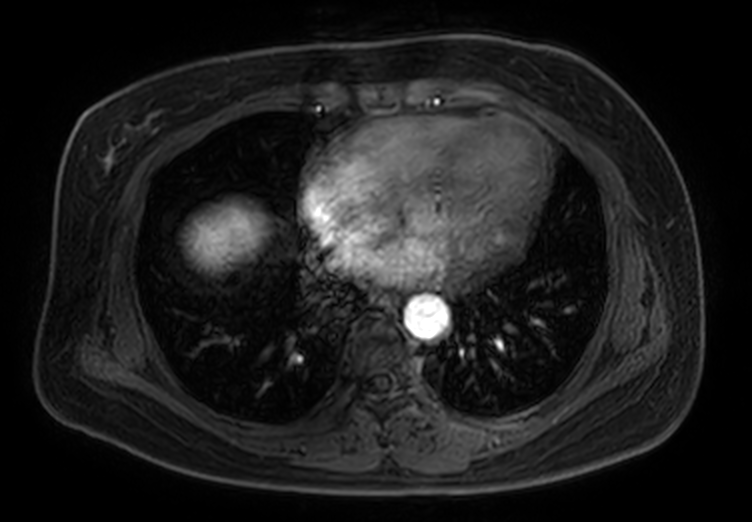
Gd-EOB-DTPA MRI, hepatobiliary phase, before liver resection: 9 axial slices through the liver, ordered from head to feet.
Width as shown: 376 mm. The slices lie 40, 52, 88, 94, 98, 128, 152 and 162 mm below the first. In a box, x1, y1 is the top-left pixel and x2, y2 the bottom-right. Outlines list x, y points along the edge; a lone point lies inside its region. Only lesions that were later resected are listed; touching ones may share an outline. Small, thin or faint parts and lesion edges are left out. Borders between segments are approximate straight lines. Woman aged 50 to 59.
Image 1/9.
Cuts segment 8.
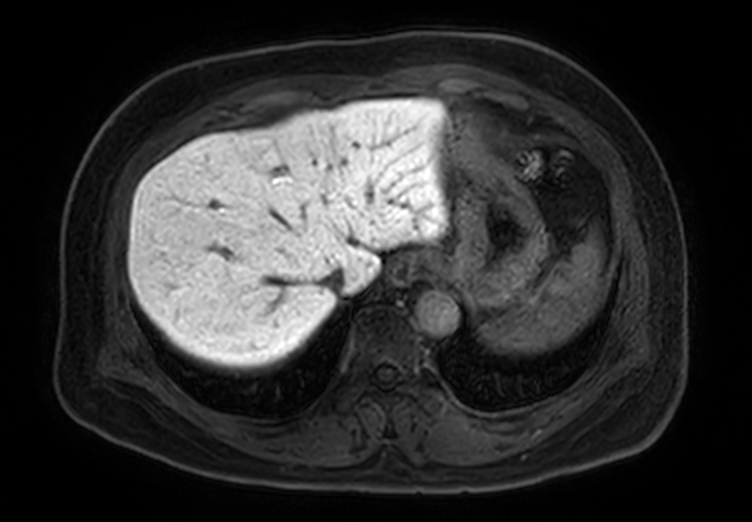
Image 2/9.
Cuts segments 1, 2, 4, 7 and 8.
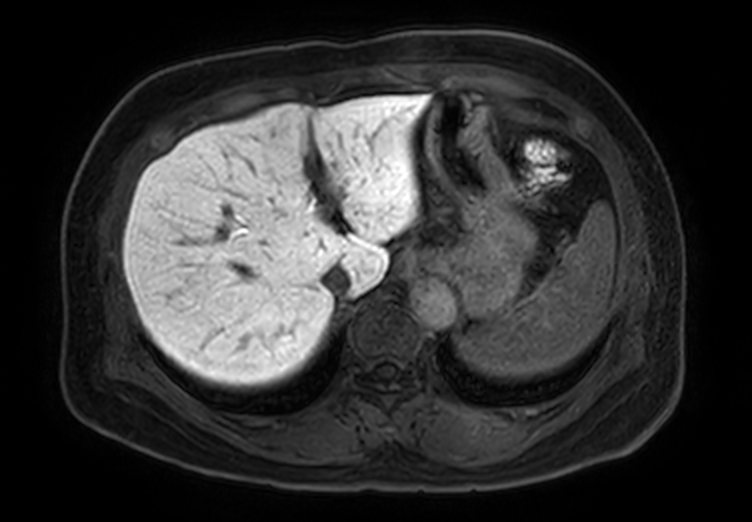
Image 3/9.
Cuts segments 1, 3, 4, 7 and 8.
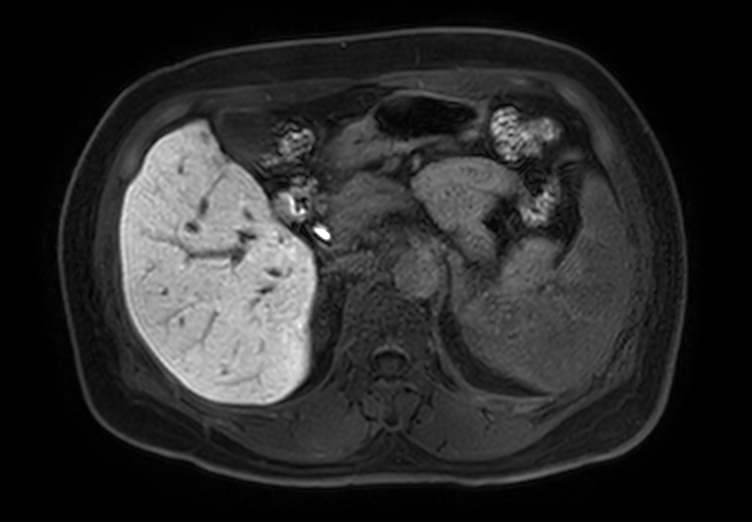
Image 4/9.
Cuts segments 5 and 6.
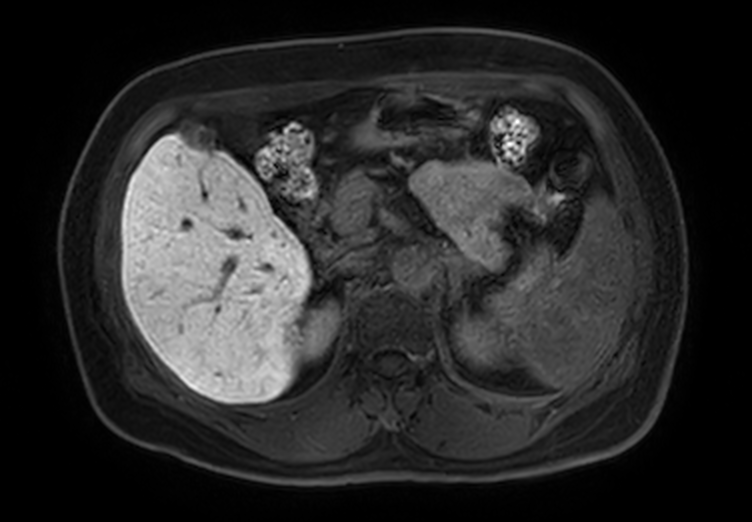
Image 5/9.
Cuts segments 5 and 6. Lesion at x1=180 y1=120 x2=223 y2=151, in segment 5, longest diameter 24 mm here, hypointense to the surrounding liver.
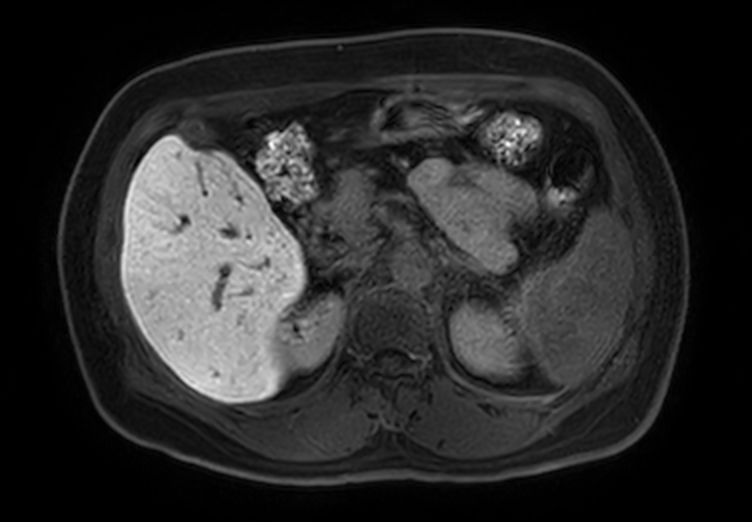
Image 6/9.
Cuts segments 5 and 6. Lesion at x1=178 y1=120 x2=215 y2=151, in segment 5, longest diameter 20 mm here, hypointense relative to the liver.
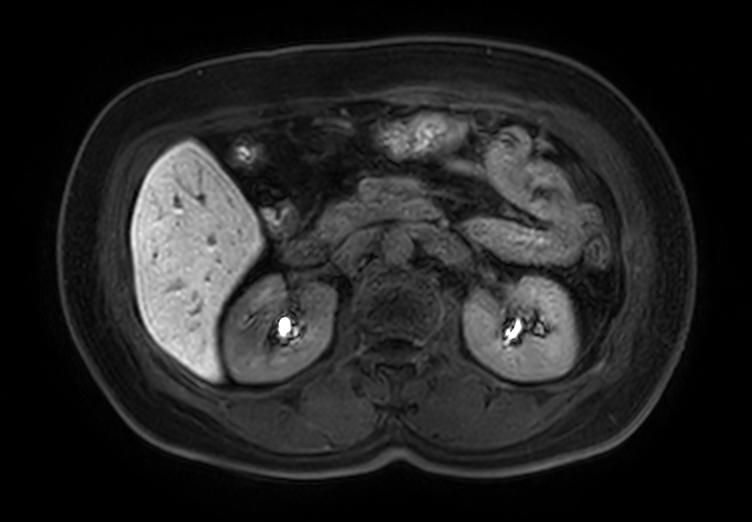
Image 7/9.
Cuts segments 5 and 6.
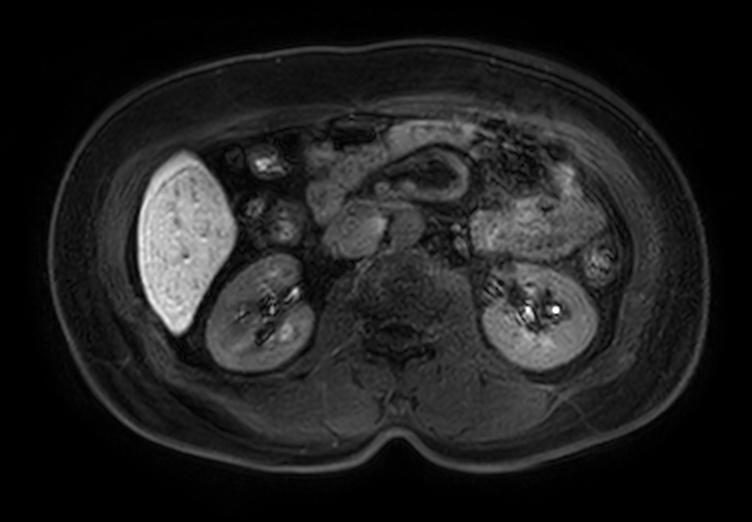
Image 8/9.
Cuts segments 5 and 6.
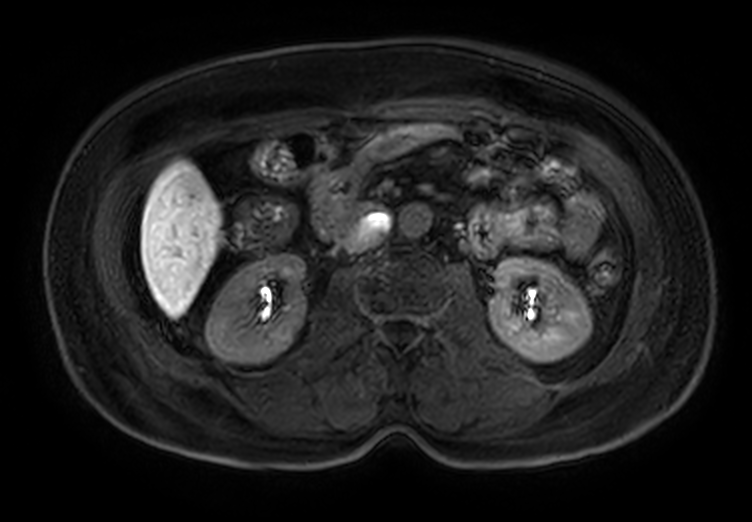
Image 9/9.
Cuts the liver.
Overall: lesion in segment 5, up to 24 mm across; later resected. Pathology after resection: hepatocellular carcinoma.